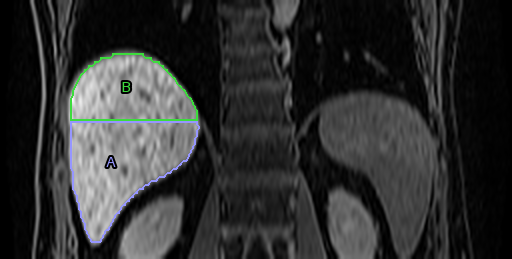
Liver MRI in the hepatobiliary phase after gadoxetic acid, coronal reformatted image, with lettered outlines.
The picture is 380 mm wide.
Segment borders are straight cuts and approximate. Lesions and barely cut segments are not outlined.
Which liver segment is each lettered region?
A: segment VI
B: segment VII